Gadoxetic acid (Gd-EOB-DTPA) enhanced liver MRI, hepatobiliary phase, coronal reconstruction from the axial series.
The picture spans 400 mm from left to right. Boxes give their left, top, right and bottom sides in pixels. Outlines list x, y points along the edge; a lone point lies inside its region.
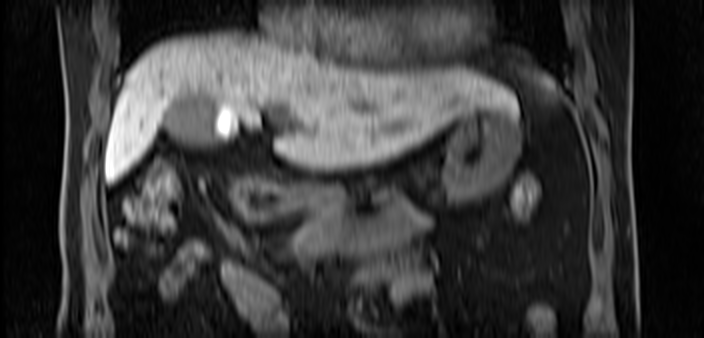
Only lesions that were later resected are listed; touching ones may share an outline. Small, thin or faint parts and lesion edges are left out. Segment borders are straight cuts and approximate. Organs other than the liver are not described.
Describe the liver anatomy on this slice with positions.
Segment II is seen at (332, 92). Segment III: (317, 144). Segment IV: (250, 73). Segment V lies at (131, 135). Segment VIII: (183, 65).